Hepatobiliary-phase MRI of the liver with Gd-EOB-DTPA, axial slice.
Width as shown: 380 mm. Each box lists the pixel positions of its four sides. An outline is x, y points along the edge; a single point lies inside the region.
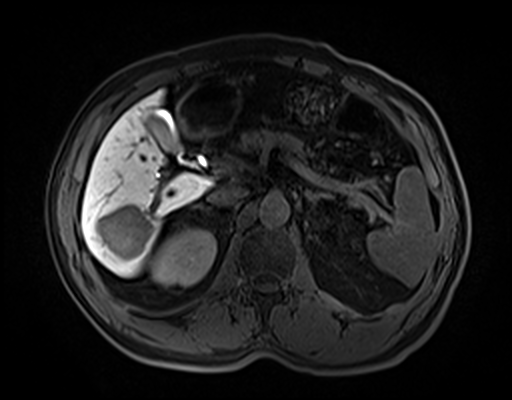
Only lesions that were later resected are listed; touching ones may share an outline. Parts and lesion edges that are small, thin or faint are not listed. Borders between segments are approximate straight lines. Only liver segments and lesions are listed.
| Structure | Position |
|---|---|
| segment IV | outline (158, 90) (161, 90) (163, 92) (163, 95) (161, 96) (161, 99) (157, 103) (144, 107) (141, 110) (141, 113) (134, 109) (140, 102) (143, 102) (148, 96) (155, 94) |
| segment V | outline (132, 108) (139, 112) (145, 131) (163, 154) (163, 161) (157, 170) (157, 185) (160, 188) (165, 188) (182, 174) (193, 174) (211, 180) (213, 185) (197, 197) (108, 197) (84, 201) (90, 170) (104, 138) (112, 126) |
| segment VI | outline (108, 198) (147, 198) (154, 202) (168, 198) (193, 199) (161, 216) (157, 235) (149, 246) (147, 255) (139, 264) (139, 269) (133, 275) (120, 275) (106, 267) (92, 253) (82, 231) (84, 202) |
| lesion | left=98, top=206, right=153, bottom=261; located in segment VI; measuring 42 mm on this slice; hypointense to the surrounding liver |